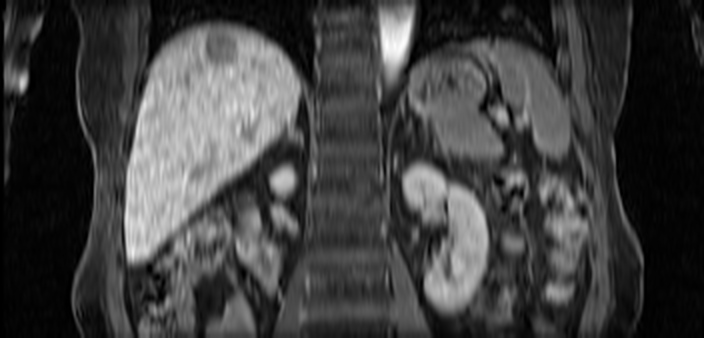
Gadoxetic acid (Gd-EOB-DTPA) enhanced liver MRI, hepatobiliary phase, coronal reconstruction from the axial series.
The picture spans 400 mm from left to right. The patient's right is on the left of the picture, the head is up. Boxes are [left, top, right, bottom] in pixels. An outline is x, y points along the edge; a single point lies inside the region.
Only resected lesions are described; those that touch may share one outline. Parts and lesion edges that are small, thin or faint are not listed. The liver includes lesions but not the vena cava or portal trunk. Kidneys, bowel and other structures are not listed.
{"liver": "[124, 26, 299, 263]", "spleen": "[440, 116, 499, 157] and [498, 42, 565, 152]", "focal liver lesion": "[206, 32, 235, 68]; 23 mm across on this slice; darker than the surrounding parenchyma"}